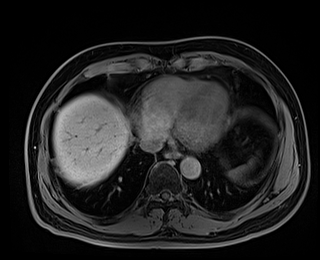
Preoperative liver MRI, hepatobiliary phase (gadoxetate), axial image.
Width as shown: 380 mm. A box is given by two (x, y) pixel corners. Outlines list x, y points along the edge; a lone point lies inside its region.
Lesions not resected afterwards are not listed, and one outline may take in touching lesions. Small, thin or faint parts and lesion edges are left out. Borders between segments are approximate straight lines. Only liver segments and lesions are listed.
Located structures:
- Couinaud segment IV: outline (86, 95) (94, 95) (102, 98) (116, 108) (122, 114) (126, 122) (127, 135) (112, 130) (64, 108) (73, 100)
- Couinaud segment VII: outline (120, 156) (121, 156) (117, 163) (104, 177) (90, 184) (82, 185) (74, 183) (64, 176) (65, 174)
- Couinaud segment VIII: outline (63, 109) (126, 136) (126, 142) (122, 154) (63, 174) (57, 160) (54, 145) (55, 125) (57, 117)
This slice passes through no resected lesion.